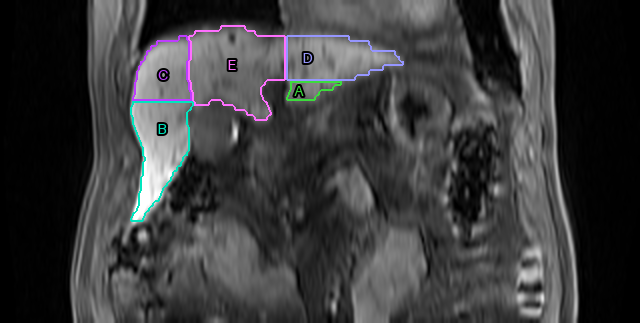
Hepatobiliary-phase MRI of the liver with Gd-EOB-DTPA, coronal reconstruction from the axial series, with lettered outlines.
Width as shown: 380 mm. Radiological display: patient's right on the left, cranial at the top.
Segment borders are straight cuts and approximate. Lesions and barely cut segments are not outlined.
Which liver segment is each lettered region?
A: segment III (left lateral section, inferior)
B: segment V (right anterior section, inferior)
C: segment VIII (right anterior section, superior)
D: segment II (left lateral section, superior)
E: segment IV (left medial section)